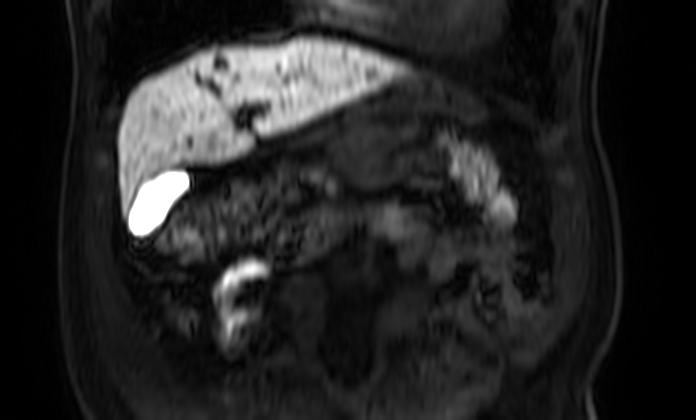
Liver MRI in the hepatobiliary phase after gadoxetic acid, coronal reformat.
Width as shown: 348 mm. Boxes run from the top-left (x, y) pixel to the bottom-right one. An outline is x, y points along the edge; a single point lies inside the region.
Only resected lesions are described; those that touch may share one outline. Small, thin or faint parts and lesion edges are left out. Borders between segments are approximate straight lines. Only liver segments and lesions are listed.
Segment II (left lateral section, superior) is seen at outline 299,36 336,36 341,44 374,48 389,60 411,66 406,75 395,75 376,91 361,95 365,102 356,107 322,115 268,115 268,107 252,107 252,44 286,44. Segment III (left lateral section, inferior) is seen at outline 253,116 315,116 315,118 312,123 305,123 298,131 255,131. Segment IV (left medial section) lies at outline 218,44 251,44 251,107 237,107 231,114 237,117 235,122 241,128 251,133 253,150 230,163 200,163 202,89 198,81. Segment V (right anterior section, inferior) is seen at outline 122,148 199,148 199,163 187,163 184,167 151,167 145,171 139,177 135,189 137,194 129,197 131,206 125,218 121,219 126,210 120,198. Segment VIII (right anterior section, superior) is seen at outline 217,44 197,81 199,147 121,147 116,141 126,118 122,113 138,85.
This slice passes through no resected lesion.